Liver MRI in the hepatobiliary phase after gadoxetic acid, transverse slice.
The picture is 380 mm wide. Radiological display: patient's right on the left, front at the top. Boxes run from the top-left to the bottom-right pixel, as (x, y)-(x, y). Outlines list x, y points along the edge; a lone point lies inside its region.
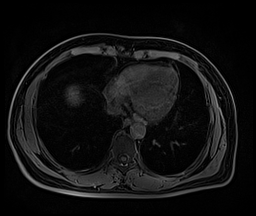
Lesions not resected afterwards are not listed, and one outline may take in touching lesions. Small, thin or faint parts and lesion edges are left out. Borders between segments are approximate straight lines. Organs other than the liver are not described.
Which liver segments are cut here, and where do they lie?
Segment VIII lies at (73, 95).